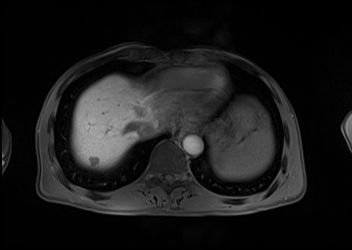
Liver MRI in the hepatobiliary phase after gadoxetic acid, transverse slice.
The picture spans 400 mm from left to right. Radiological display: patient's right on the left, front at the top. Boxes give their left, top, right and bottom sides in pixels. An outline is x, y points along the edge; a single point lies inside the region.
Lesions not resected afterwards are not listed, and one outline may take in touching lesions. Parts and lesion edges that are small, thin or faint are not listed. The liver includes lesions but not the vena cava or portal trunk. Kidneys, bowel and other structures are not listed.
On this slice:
- Liver: outline (111, 76) (120, 76) (149, 94) (171, 94) (187, 98) (203, 108) (203, 114) (190, 121) (164, 121) (160, 117) (155, 125) (150, 114) (145, 120) (131, 122) (130, 129) (136, 131) (138, 139) (120, 156) (114, 166) (109, 169) (88, 168) (80, 164) (74, 154) (76, 107) (92, 86)
- Spleen: left=219, top=132, right=269, bottom=176
No lesion that was later resected is cut by this slice.